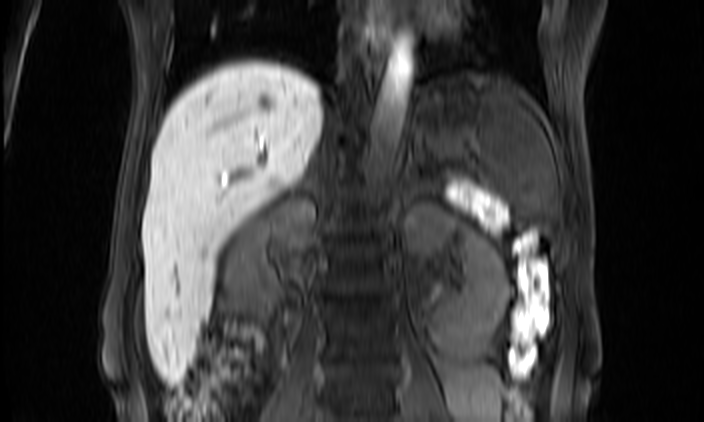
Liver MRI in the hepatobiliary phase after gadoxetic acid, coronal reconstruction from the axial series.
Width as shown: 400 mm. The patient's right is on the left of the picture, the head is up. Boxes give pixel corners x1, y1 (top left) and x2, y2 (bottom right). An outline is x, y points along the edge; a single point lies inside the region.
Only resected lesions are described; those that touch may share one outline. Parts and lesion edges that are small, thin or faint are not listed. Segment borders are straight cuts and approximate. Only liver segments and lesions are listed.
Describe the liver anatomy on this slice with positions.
Segment VI is seen at outline 149,184 287,185 247,215 227,238 227,246 217,254 219,272 211,315 187,365 182,384 165,384 158,378 144,325 146,259 142,246 142,217. Segment VII: x1=150 y1=58 x2=319 y2=184.